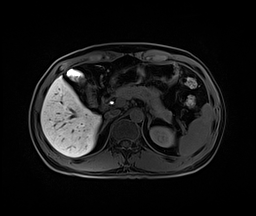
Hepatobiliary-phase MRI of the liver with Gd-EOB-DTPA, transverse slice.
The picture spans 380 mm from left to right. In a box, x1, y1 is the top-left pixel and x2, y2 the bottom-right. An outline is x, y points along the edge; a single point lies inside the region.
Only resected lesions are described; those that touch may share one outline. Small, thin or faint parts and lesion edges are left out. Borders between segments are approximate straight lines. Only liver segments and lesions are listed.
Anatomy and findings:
- Segment V: outline 61,75 62,75 63,80 69,86 84,106 88,108 96,115 99,116 100,118 42,115 42,111 45,104 47,94 51,86
- Segment VI: outline 42,116 101,119 100,124 95,130 95,141 91,150 85,154 75,157 71,157 66,154 60,153 48,141 44,132 42,130
No lesion that was later resected is cut by this slice.